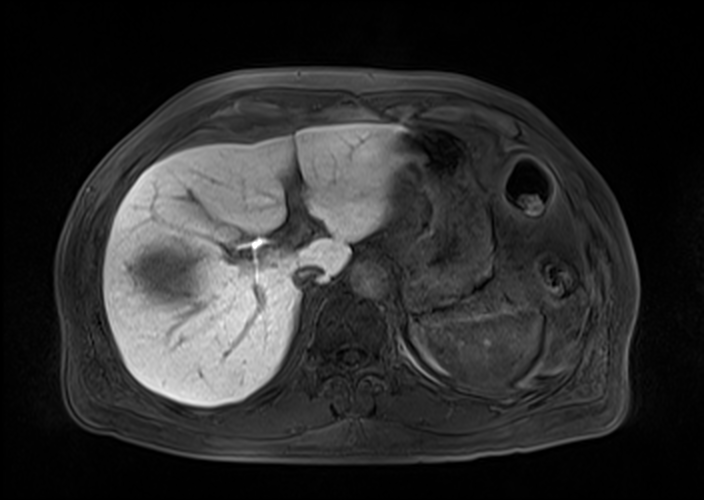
Preoperative liver MRI, hepatobiliary phase (gadoxetate), axial image.
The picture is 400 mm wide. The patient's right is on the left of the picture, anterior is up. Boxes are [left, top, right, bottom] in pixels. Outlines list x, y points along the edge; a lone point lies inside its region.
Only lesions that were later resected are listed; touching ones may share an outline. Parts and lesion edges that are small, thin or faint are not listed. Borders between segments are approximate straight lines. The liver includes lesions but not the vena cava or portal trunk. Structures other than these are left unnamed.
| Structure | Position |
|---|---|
| liver | outline 342,124 405,126 395,136 397,161 387,182 385,209 369,233 347,242 351,255 327,283 316,283 319,267 293,268 289,279 297,299 273,373 245,397 217,405 178,401 144,385 124,361 104,291 114,220 138,178 184,150 272,138 295,142 300,130 |
| spleen | outline 496,320 533,320 521,353 501,381 478,383 452,373 430,345 432,330 483,326 |
| liver lesion | outline 166,236 205,244 201,264 203,279 199,293 193,299 156,305 136,287 128,260 135,258 148,244; located in Couinaud segment V; 46 mm across on this slice; darker than the surrounding parenchyma |